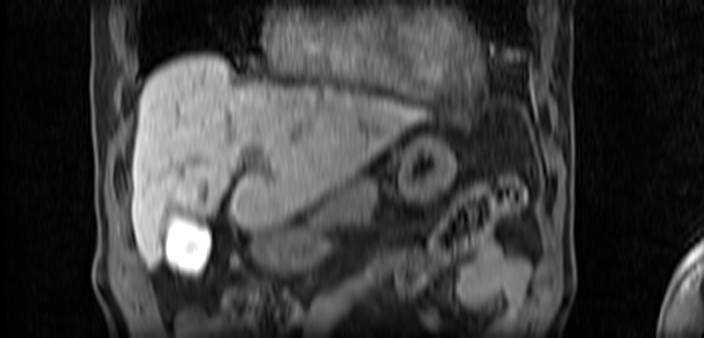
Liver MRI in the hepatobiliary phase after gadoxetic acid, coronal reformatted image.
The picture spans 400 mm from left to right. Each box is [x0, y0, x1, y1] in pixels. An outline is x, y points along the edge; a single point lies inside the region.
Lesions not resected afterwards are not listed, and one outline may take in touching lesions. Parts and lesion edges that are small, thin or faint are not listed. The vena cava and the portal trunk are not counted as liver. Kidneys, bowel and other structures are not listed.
The liver is seen at outline 193,53 224,58 231,85 406,100 429,114 367,157 334,189 325,189 296,216 286,216 284,226 262,231 235,226 230,205 171,210 159,228 161,262 147,268 132,220 138,101 155,69.